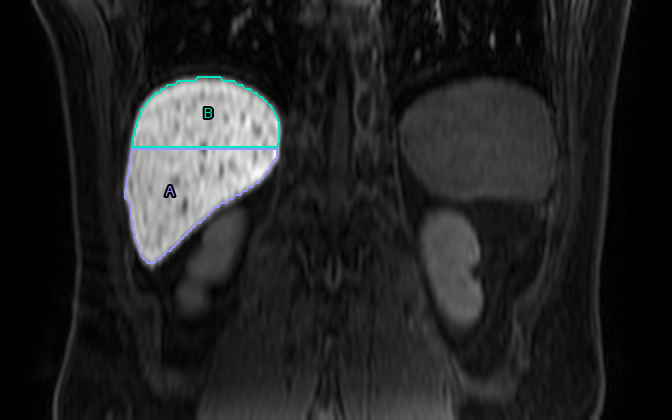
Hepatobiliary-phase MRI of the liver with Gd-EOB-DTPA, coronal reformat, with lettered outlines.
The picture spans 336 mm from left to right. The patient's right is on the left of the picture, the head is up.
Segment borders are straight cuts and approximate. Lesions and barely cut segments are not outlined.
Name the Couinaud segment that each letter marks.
A: segment VI (right posterior section, inferior)
B: segment VII (right posterior section, superior)